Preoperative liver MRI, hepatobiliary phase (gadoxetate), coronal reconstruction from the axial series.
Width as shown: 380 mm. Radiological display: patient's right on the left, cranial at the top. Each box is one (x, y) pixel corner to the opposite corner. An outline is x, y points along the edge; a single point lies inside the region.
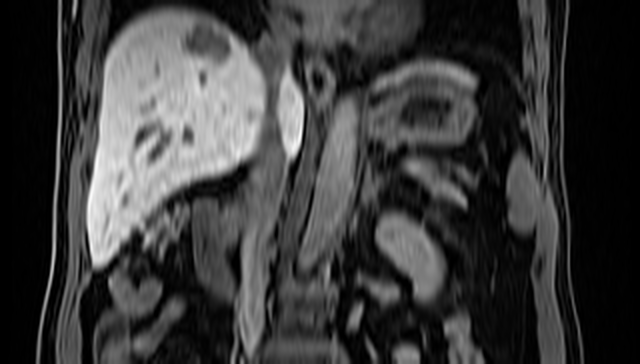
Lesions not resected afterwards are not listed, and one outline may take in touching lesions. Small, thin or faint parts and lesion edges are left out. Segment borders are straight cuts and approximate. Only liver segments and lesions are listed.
Segment 1 occupies (276, 71) to (305, 156). Segment 2 is seen at outline 417,61 456,61 465,71 473,72 473,89 468,95 455,95 462,89 460,82 439,80 436,75 411,75 380,90 370,84 377,76 392,76 397,66 414,66. Segment 5 occupies (86, 126) to (251, 257). Segment 8 is seen at (98, 10) to (269, 126). The hepatic lesion occupies (180, 15) to (233, 65), located in segment 8, measuring 35 mm on this slice, hypointense to the surrounding liver.